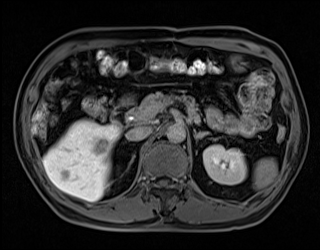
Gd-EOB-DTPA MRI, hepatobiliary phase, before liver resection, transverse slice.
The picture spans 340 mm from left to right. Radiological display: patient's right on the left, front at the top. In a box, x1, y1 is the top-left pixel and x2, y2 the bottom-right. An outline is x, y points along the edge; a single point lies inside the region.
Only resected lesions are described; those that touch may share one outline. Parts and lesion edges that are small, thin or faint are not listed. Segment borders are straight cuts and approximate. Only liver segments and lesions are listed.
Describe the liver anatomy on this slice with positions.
Segment V occupies x1=57 y1=118 x2=121 y2=139. Segment VI occupies x1=42 y1=137 x2=117 y2=200. Focal liver lesion 1 lies at x1=60 y1=169 x2=70 y2=180, in segment VI, longest diameter 13 mm here, hypointense to the surrounding liver. Focal liver lesion 2 occupies x1=91 y1=138 x2=109 y2=155, located in segment VI, measuring 22 mm on this slice, hypointense relative to the liver.